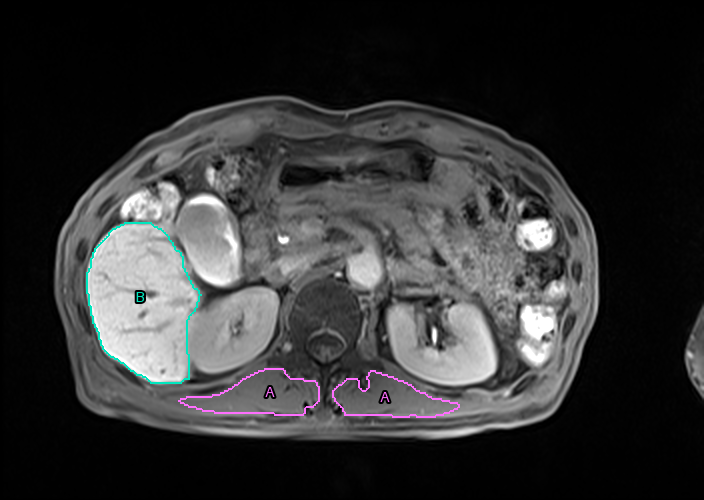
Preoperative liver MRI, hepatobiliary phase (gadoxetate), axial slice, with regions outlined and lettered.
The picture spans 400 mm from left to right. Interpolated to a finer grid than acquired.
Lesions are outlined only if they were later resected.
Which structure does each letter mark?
A: paraspinal muscle group
B: liver